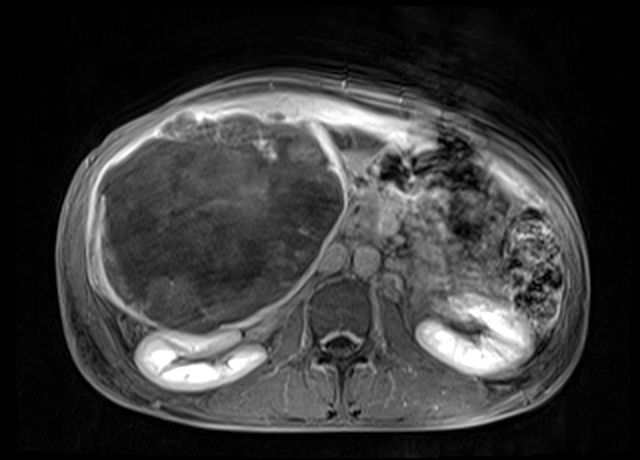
Gadoxetic acid (Gd-EOB-DTPA) enhanced liver MRI, hepatobiliary phase, axial slice.
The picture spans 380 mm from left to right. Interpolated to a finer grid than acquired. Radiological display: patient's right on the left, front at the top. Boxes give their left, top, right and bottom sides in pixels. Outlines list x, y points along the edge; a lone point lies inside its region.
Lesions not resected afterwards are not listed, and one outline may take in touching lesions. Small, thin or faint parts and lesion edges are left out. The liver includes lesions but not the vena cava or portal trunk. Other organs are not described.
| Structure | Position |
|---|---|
| liver | box left=84, top=94, right=437, bottom=337 and outline (468, 146) (491, 146) (499, 150) (506, 158) (515, 162) (535, 184) (539, 193) (543, 196) (545, 207) (532, 205) (527, 199) (518, 195) (509, 187) (496, 181) (484, 169) (476, 154) |
| right paraspinal muscle group (erector spinae) | (301, 394) |
| left paraspinal muscle group (erector spinae) | left=348, top=368, right=485, bottom=419 |
| hepatic lesion | left=92, top=110, right=343, bottom=337; longest diameter 155 mm here; hypointense to the surrounding liver |